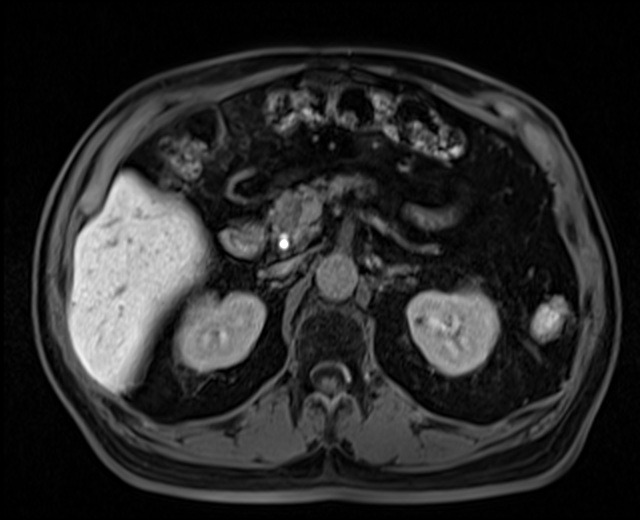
Gadoxetic acid (Gd-EOB-DTPA) enhanced liver MRI, hepatobiliary phase, axial slice.
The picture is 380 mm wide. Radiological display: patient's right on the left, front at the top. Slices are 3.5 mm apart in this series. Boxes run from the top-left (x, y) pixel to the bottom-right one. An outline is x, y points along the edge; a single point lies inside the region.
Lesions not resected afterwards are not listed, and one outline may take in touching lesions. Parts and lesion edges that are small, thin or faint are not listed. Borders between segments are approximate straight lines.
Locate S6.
Outline 140,310 167,311 159,320 151,353 133,383 123,391 112,391 98,383 78,359 70,341 68,318 80,314.
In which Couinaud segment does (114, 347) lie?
S6.
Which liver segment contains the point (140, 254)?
S5.
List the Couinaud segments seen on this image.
S4, S5 and S6.